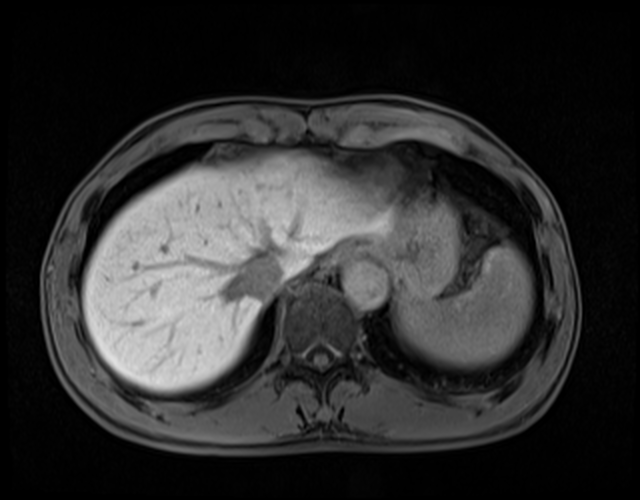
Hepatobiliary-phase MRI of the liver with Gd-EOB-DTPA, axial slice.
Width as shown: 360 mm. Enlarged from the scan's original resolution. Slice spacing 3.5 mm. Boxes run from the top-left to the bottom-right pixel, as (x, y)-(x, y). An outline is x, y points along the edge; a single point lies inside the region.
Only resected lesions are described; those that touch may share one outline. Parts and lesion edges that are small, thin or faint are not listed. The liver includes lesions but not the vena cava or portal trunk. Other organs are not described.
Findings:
- Liver: (82, 154)-(393, 393)
- Spleen: (398, 248)-(531, 361)